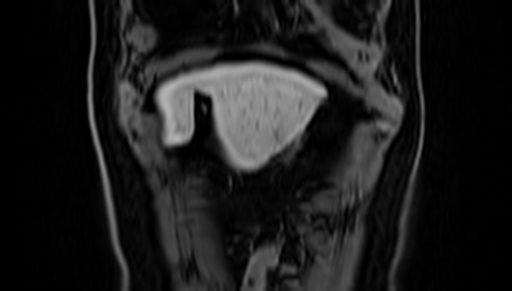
Preoperative liver MRI, hepatobiliary phase (gadoxetate), coronal reformatted image.
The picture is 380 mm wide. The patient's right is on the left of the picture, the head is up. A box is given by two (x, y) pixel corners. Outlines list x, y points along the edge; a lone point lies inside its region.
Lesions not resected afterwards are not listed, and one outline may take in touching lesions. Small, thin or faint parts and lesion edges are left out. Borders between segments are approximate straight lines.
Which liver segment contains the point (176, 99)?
Segment 4.
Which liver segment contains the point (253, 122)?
Segment 3.
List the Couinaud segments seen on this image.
Segments 2, 3 and 4.